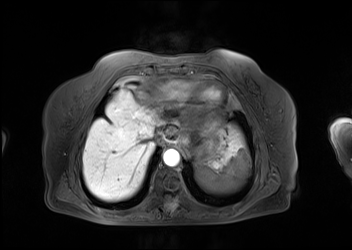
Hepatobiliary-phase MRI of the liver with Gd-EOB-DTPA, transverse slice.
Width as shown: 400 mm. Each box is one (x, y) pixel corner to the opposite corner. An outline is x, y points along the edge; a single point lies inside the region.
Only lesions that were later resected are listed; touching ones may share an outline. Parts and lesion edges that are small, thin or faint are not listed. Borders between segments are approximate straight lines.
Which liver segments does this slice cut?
Segments 4, 7 and 8.
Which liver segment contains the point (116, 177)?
Segment 7.